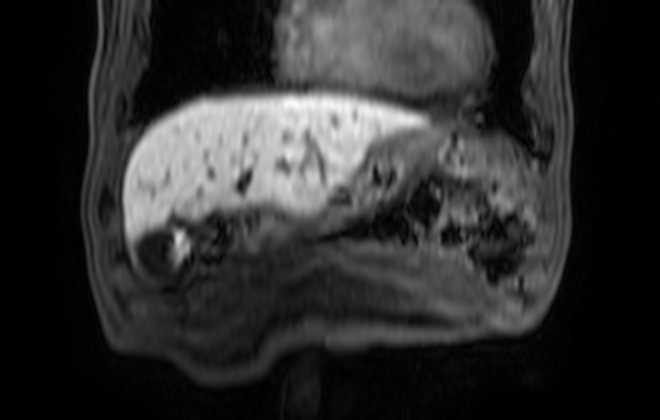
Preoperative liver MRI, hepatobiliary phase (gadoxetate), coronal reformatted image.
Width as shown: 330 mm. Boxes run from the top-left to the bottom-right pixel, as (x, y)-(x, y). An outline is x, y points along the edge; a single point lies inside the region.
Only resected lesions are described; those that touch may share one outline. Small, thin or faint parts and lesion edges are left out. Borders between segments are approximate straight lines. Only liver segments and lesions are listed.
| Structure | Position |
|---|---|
| S2 | (248, 92)-(425, 147) |
| S3 | (246, 148)-(363, 214) |
| S4 | (126, 96)-(255, 227) |
| S5 | outline (126, 180) (131, 185) (137, 197) (137, 202) (147, 225) (144, 231) (135, 235) (132, 239) (129, 239) (126, 234) (126, 217) (124, 214) (124, 189) |
This slice passes through no resected lesion.